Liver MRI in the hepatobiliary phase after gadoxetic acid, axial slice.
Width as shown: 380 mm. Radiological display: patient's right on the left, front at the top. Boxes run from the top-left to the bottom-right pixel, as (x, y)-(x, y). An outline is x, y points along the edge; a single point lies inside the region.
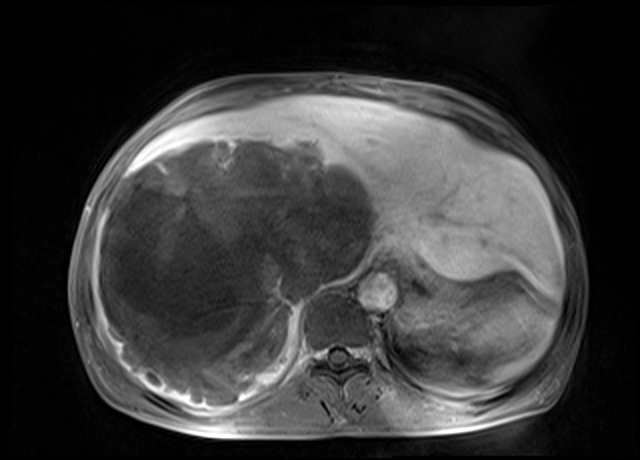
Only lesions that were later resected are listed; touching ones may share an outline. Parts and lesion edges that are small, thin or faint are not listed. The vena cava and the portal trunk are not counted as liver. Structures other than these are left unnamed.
Anatomy and findings:
- Liver: outline (270, 96) (365, 96) (447, 116) (539, 178) (561, 226) (567, 295) (555, 333) (533, 365) (511, 377) (496, 375) (498, 364) (529, 358) (554, 321) (552, 304) (518, 268) (450, 277) (405, 237) (386, 241) (347, 281) (307, 298) (295, 320) (289, 367) (249, 403) (196, 407) (142, 385) (120, 365) (92, 303) (92, 258) (122, 168) (184, 120)
- Spleen: outline (510, 286) (521, 288) (534, 306) (551, 314) (555, 320) (545, 347) (523, 373) (491, 389) (446, 389) (420, 379) (402, 363) (394, 349) (396, 336) (422, 328) (435, 328) (458, 314) (483, 306)
- Focal liver lesion: outline (222, 136) (317, 142) (326, 166) (347, 164) (371, 190) (379, 219) (359, 269) (291, 308) (287, 361) (257, 376) (267, 387) (247, 403) (212, 407) (152, 387) (122, 361) (106, 331) (96, 264) (106, 200) (124, 174) (174, 146); measuring 179 mm on this slice; hypointense to the surrounding liver